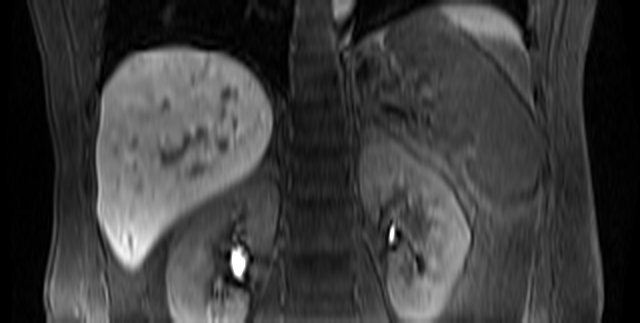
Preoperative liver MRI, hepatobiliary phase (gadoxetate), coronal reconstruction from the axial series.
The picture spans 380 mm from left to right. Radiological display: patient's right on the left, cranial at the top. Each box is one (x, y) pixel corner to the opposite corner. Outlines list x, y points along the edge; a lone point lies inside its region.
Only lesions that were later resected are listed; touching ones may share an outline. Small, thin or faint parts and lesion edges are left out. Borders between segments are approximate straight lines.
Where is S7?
Outline 137,51 220,51 231,62 239,62 255,78 269,111 102,112 104,88 122,62 128,62.
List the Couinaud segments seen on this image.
S2, S6 and S7.
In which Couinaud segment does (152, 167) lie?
S6.
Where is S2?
(474, 22).